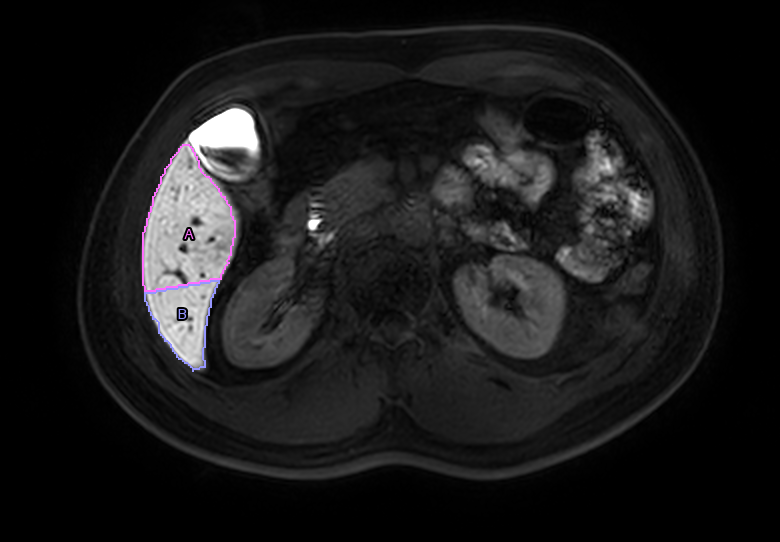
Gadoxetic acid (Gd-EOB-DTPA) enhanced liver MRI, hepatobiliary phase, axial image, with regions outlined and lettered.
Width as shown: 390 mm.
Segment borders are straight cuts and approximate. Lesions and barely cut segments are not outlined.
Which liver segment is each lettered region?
A: S5
B: S6